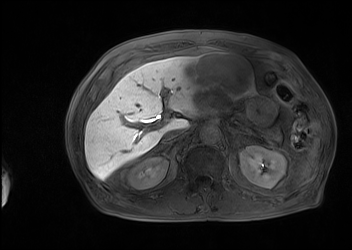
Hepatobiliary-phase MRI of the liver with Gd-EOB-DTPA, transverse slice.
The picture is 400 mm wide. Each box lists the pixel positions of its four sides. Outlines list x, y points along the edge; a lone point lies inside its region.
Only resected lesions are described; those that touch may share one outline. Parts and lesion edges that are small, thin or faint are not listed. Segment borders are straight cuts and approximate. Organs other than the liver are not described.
Segment I occupies left=163, top=118, right=188, bottom=133. Segment III is seen at left=163, top=51, right=257, bottom=117. Segment IV occupies outline (162, 60) (167, 88) (164, 88) (161, 91) (160, 99) (162, 110) (156, 114) (119, 83) (129, 73) (142, 66). Segment VII occupies left=85, top=133, right=163, bottom=178. Segment VIII is seen at outline (118, 84) (156, 115) (156, 117) (163, 123) (162, 132) (86, 132) (86, 125) (91, 114). The liver lesion is seen at left=183, top=53, right=252, bottom=111, in segment III, longest diameter 81 mm here, darker than the surrounding parenchyma.